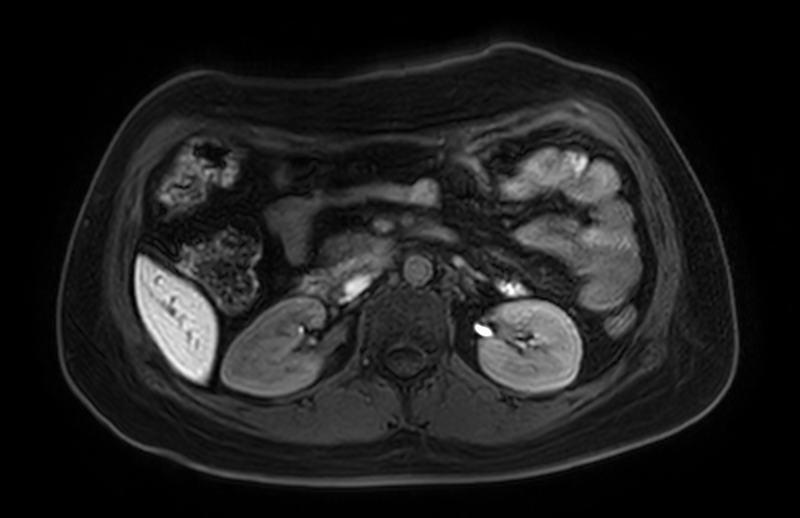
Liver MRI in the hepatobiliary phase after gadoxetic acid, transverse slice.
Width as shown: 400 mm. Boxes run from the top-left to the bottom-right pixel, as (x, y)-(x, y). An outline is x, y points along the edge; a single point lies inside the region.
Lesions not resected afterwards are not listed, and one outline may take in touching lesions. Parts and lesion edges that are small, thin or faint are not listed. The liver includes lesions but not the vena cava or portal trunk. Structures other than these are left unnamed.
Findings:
- Liver: outline (138, 258) (147, 258) (162, 272) (193, 288) (209, 306) (215, 320) (215, 347) (203, 379) (184, 375) (166, 357) (148, 329) (136, 297)
- Right back muscle group (paraspinal): outline (374, 386) (391, 390) (399, 398) (401, 409) (386, 415) (383, 431) (373, 437) (304, 439) (260, 427) (242, 415) (242, 410) (311, 410) (316, 396) (330, 390) (357, 392) (369, 404) (374, 401)
- Left back muscle group (paraspinal): outline (458, 382) (467, 382) (472, 390) (487, 388) (494, 400) (509, 402) (516, 412) (564, 402) (567, 407) (514, 435) (511, 441) (501, 443) (446, 437) (434, 433) (431, 421) (416, 423) (412, 402) (420, 390) (435, 386) (443, 396)